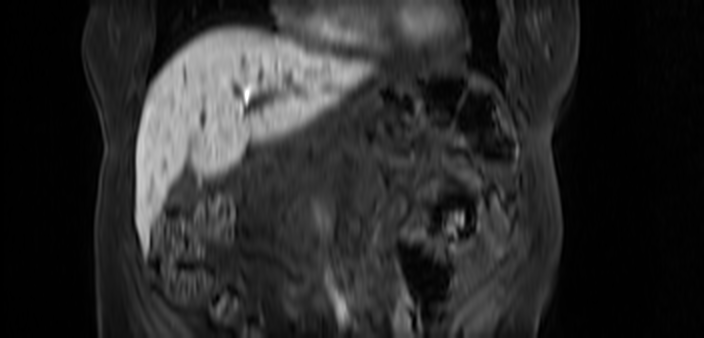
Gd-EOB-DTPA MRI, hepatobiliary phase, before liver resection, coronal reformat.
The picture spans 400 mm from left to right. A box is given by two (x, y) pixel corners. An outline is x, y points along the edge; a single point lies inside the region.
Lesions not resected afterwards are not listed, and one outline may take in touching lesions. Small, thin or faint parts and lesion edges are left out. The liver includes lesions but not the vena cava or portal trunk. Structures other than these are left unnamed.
The liver is seen at outline (225, 21) (246, 21) (248, 26) (282, 37) (301, 53) (324, 58) (327, 63) (368, 63) (369, 72) (298, 131) (285, 131) (272, 142) (246, 142) (235, 167) (226, 173) (181, 168) (167, 186) (157, 220) (151, 223) (149, 257) (145, 258) (136, 220) (134, 154) (146, 96) (180, 48).